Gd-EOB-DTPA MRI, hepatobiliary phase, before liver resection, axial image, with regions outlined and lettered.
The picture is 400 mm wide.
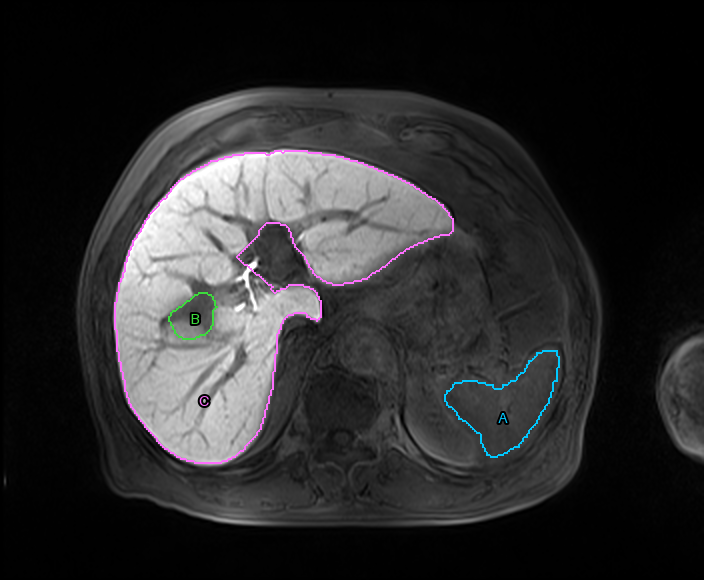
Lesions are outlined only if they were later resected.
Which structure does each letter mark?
A: spleen
B: focal liver lesion (later resected)
C: liver